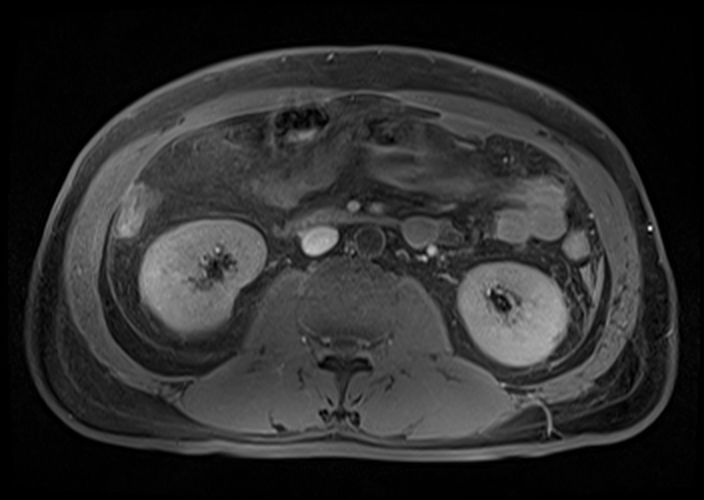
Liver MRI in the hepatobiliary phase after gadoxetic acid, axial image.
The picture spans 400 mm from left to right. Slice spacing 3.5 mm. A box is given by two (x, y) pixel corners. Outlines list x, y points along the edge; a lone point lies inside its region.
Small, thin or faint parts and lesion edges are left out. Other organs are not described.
{"right paraspinal muscle group": "(188, 362)-(339, 431)", "left paraspinal muscle group": "(344, 368)-(511, 439)"}